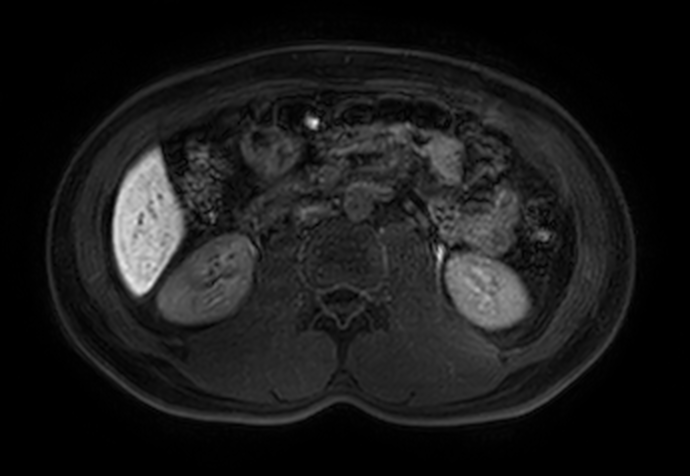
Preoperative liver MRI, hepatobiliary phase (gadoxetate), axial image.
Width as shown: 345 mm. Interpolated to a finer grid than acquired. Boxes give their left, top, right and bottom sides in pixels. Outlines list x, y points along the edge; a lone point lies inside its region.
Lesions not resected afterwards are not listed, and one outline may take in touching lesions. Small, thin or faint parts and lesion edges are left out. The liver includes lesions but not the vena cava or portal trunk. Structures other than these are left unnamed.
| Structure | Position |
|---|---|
| liver | left=114, top=152, right=181, bottom=293 |
| right paraspinal muscle group | left=190, top=324, right=333, bottom=399 |
| left paraspinal muscle group | left=348, top=326, right=499, bottom=405 |
This slice passes through no resected lesion.